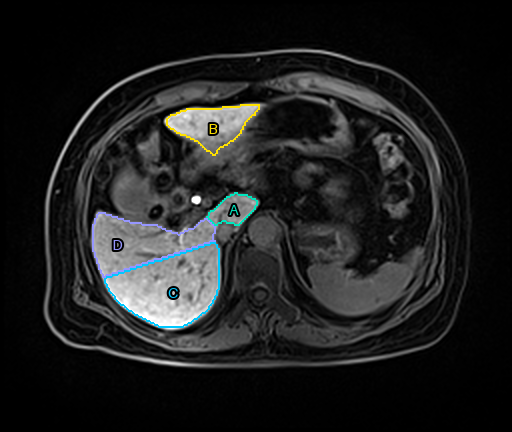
Gadoxetic acid (Gd-EOB-DTPA) enhanced liver MRI, hepatobiliary phase, axial slice, with lettered outlines.
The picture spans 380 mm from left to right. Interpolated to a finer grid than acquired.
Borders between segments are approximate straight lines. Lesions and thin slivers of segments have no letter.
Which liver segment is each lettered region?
A: segment 1
B: segment 3
C: segment 6
D: segment 5